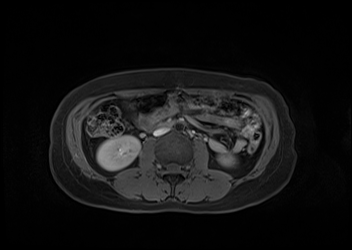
Hepatobiliary-phase MRI of the liver with Gd-EOB-DTPA, axial slice.
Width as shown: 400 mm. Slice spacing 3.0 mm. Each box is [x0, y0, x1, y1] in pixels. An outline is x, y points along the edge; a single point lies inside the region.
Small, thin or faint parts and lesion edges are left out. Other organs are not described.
The right back muscle group (paraspinal) is seen at [115, 177, 170, 200]. Left back muscle group (paraspinal): [175, 178, 229, 201].